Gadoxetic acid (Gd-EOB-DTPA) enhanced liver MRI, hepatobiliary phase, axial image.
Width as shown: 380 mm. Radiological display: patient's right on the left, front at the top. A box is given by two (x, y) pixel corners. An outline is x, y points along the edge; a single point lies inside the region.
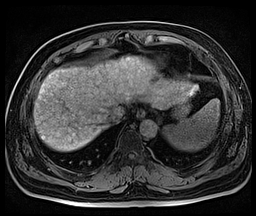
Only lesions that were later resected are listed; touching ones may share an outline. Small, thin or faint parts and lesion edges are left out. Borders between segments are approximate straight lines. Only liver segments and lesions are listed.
Segment I: (113, 107)-(123, 116). Segment II lies at (95, 56)-(197, 111). Segment IV lies at outline (92, 66) (95, 66) (107, 110) (43, 85) (47, 76) (57, 69). Segment VII lies at outline (101, 123) (102, 123) (105, 127) (92, 139) (85, 144) (70, 150) (58, 150) (53, 148) (43, 140) (39, 133) (41, 132) (94, 125). Segment VIII is seen at outline (42, 85) (106, 110) (108, 111) (108, 114) (106, 116) (105, 120) (100, 123) (39, 132) (37, 130) (34, 119) (34, 107). The liver lesion lies at (149, 76)-(160, 84), lying in segment II, measuring 19 mm on this slice, hypointense relative to the liver.